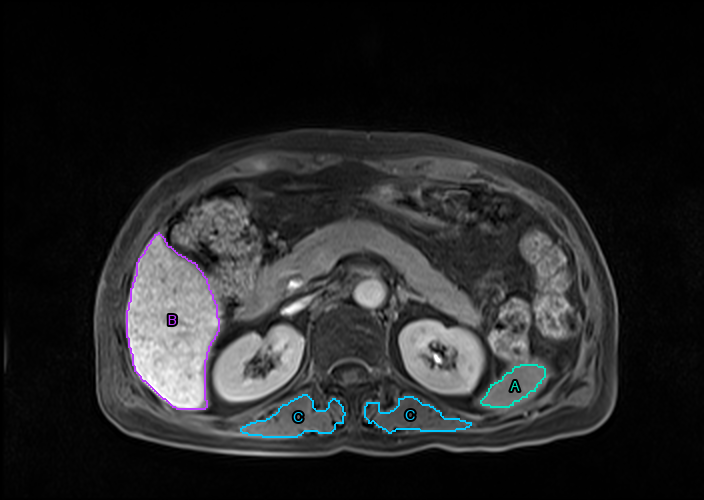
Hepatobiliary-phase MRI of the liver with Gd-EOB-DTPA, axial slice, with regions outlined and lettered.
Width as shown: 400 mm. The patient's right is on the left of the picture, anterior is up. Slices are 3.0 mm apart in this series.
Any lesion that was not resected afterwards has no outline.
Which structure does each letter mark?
A: spleen
B: liver
C: paraspinal musculature